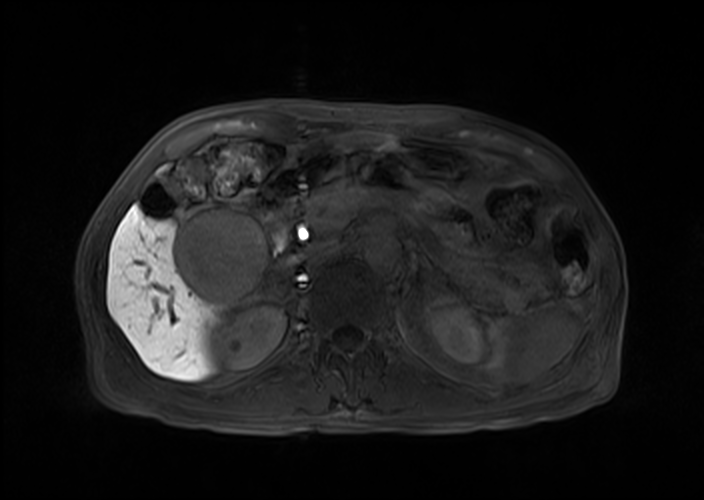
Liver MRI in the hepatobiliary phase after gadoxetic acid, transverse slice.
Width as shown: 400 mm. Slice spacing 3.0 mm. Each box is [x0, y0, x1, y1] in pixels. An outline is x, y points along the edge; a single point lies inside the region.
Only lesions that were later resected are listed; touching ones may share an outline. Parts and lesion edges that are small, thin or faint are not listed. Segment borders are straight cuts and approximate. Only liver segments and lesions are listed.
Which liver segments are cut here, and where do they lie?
Segment V lies at outline 134,204 148,218 156,222 171,220 176,228 198,208 227,206 251,214 265,228 269,244 265,277 261,283 108,283 110,246 118,226. Segment VI: outline 108,284 259,285 243,301 216,305 211,310 203,328 211,373 199,381 180,381 150,369 138,355 110,315. The hepatic lesion lies at outline 216,206 239,208 251,214 265,228 269,244 265,277 249,297 229,305 208,305 182,281 180,272 170,261 170,242 178,224 198,208, lying in segment V, partly also segment VI, longest diameter 59 mm here, darker than the surrounding parenchyma.